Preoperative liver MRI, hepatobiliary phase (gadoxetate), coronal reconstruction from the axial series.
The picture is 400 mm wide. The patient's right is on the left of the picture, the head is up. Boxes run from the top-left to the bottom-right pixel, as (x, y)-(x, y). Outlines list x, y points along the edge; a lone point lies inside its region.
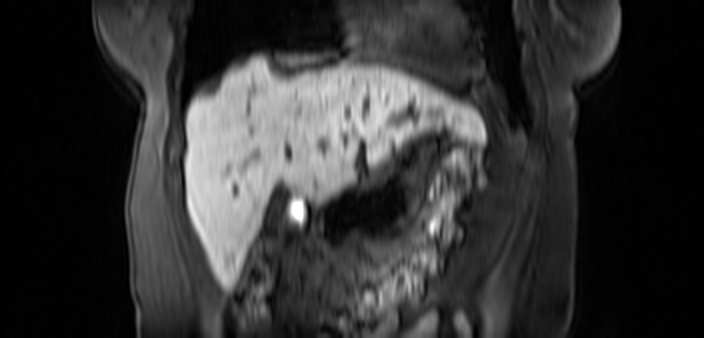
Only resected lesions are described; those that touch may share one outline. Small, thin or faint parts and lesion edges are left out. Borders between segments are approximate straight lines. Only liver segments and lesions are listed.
S2: outline (346, 69) (398, 69) (401, 74) (424, 79) (441, 95) (478, 111) (489, 142) (457, 142) (448, 131) (417, 131) (408, 142) (363, 142) (350, 114). S3: outline (364, 143) (405, 143) (405, 151) (393, 152) (391, 157) (385, 157) (380, 168) (369, 168). S4 occupies outline (311, 69) (345, 69) (349, 114) (361, 149) (355, 183) (337, 194) (327, 194) (324, 200) (309, 200) (287, 179) (272, 179) (270, 183) (276, 74) (279, 79) (296, 79). S5 is seen at outline (186, 180) (269, 180) (269, 204) (261, 212) (255, 236) (251, 246) (245, 249) (234, 284) (218, 283) (208, 254) (198, 241) (198, 233) (186, 209). S8 occupies outline (259, 53) (267, 59) (269, 72) (275, 74) (271, 96) (273, 146) (269, 179) (185, 179) (186, 117) (192, 101) (210, 85) (218, 85) (231, 69) (242, 69).